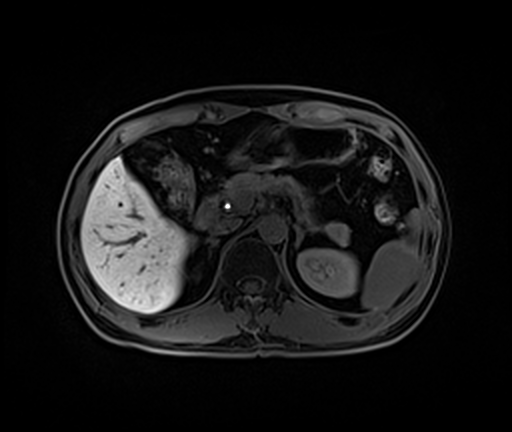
Gd-EOB-DTPA MRI, hepatobiliary phase, before liver resection, axial slice.
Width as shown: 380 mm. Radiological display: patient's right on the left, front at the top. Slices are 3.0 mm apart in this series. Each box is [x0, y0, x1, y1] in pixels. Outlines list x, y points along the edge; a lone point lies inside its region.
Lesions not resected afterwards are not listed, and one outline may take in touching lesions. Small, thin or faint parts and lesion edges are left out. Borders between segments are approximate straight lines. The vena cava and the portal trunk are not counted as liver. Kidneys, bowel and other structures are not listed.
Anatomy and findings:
- Liver: [84, 158, 187, 313]
- Spleen: [362, 242, 415, 309]
- Right paraspinal muscle group (erector spinae): [144, 302, 249, 339]
- Left paraspinal muscle group (erector spinae): outline 286,298 342,326 369,326 369,329 331,343 300,343 274,335 256,321 256,312 258,308 281,312 282,300